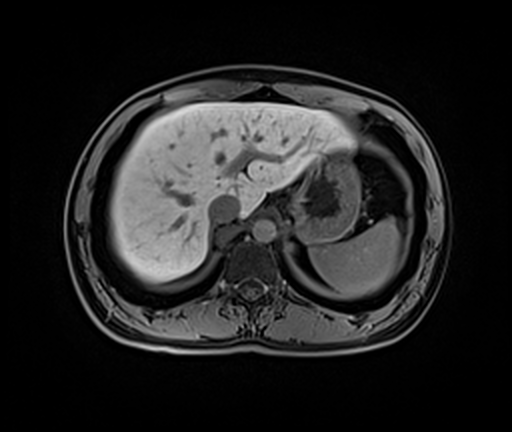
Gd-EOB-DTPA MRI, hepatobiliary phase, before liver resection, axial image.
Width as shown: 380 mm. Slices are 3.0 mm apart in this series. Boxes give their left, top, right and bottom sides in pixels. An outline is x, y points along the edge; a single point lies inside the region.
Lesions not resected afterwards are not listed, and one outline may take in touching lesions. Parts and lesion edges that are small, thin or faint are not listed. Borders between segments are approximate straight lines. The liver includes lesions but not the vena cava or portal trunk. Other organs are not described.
{"liver": "outline (202, 102) (273, 102) (323, 110) (333, 114) (349, 130) (353, 145) (320, 153) (289, 183) (266, 191) (259, 205) (245, 217) (240, 215) (240, 204) (235, 197) (227, 193) (218, 195) (207, 208) (207, 249) (201, 263) (167, 281) (146, 281) (122, 259) (114, 243) (112, 196) (118, 172) (132, 144) (152, 120)", "spleen": "outline (388, 214) (395, 216) (397, 257) (387, 275) (375, 287) (363, 291) (338, 289) (316, 271) (308, 255) (310, 246) (327, 248) (347, 244) (360, 234) (371, 230)"}
This slice passes through no resected lesion.